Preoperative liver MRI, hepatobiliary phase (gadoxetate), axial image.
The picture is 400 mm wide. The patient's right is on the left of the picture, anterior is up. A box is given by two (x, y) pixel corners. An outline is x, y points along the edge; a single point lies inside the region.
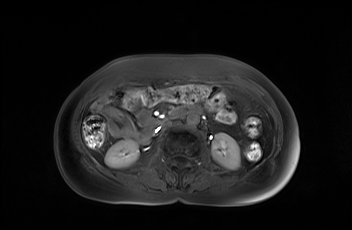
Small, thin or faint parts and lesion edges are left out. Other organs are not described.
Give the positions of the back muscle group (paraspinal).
Right back muscle group (paraspinal): (151, 178). The left back muscle group (paraspinal) lies at (206, 179).